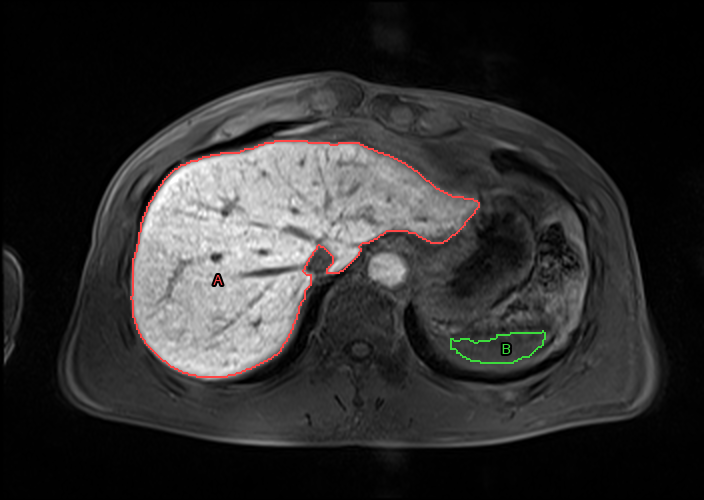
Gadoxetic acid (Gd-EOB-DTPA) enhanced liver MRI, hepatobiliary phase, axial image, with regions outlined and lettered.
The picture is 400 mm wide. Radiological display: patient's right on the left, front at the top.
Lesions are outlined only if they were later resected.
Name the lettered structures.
A: liver
B: spleen